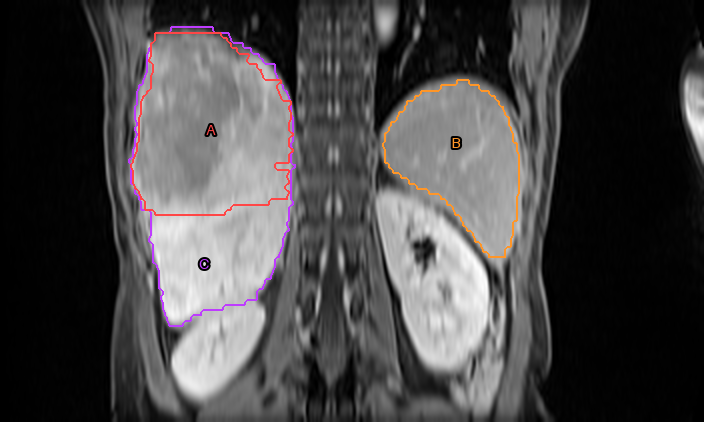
Gd-EOB-DTPA MRI, hepatobiliary phase, before liver resection, coronal reformat, with regions outlined and lettered.
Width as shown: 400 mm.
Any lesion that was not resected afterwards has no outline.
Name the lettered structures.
A: hepatic lesion (later resected)
B: spleen
C: liver